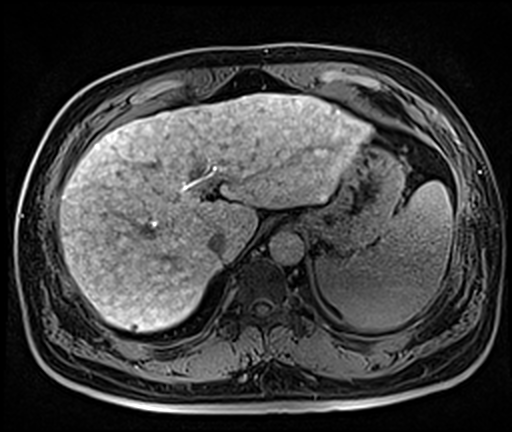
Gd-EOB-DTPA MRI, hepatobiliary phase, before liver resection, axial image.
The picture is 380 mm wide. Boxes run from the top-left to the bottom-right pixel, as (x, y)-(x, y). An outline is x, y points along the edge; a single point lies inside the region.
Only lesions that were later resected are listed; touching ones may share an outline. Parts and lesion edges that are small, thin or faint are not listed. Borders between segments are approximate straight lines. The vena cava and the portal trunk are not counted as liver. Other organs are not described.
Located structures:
- Liver: (60, 94)-(369, 331)
- Spleen: outline (428, 182) (439, 182) (449, 202) (445, 265) (435, 291) (421, 307) (395, 323) (370, 327) (350, 321) (324, 297) (318, 285) (316, 266) (322, 260) (349, 262) (373, 252) (380, 240) (388, 237) (398, 216) (408, 209) (414, 194)
No resected lesion lies on this slice.